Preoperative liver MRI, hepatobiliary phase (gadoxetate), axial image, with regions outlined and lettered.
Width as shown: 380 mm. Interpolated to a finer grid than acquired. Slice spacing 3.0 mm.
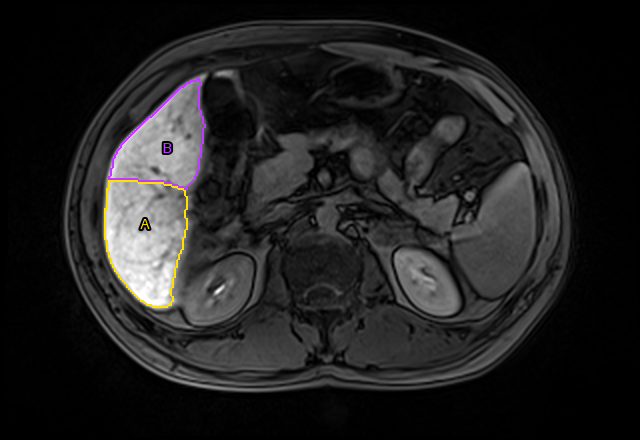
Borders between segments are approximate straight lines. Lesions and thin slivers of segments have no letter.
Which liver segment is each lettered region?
A: segment VI
B: segment V